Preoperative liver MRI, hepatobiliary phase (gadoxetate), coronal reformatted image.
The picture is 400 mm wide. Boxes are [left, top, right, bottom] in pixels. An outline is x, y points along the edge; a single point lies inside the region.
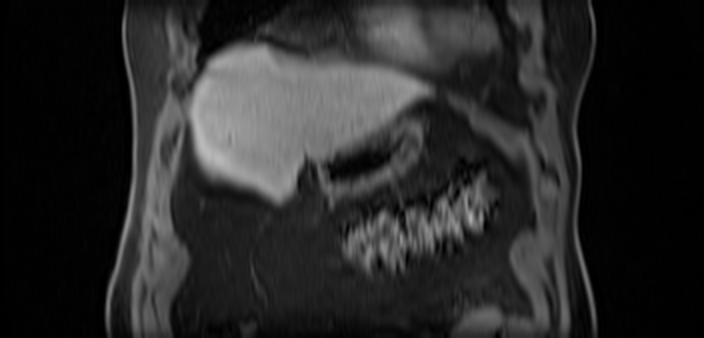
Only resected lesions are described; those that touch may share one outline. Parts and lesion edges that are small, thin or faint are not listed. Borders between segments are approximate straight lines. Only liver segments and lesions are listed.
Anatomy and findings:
- Segment II (left lateral section, superior): [314, 68, 429, 116]
- Segment III (left lateral section, inferior): outline 311,116 392,116 393,120 387,120 378,131 361,136 358,142 352,142 351,146 345,147 342,152 327,152 325,157 307,157 293,179 290,170 300,157 300,133 308,125
- Segment IV (left medial section): outline 224,48 271,48 273,58 313,69 341,64 299,133 299,157 289,170 294,200 267,200 237,179 209,173 198,157 196,132 206,122 192,101 206,88 210,59
This slice passes through no resected lesion.